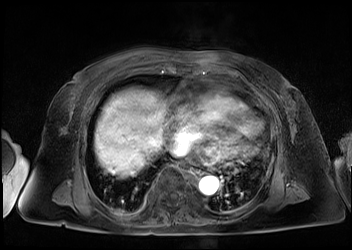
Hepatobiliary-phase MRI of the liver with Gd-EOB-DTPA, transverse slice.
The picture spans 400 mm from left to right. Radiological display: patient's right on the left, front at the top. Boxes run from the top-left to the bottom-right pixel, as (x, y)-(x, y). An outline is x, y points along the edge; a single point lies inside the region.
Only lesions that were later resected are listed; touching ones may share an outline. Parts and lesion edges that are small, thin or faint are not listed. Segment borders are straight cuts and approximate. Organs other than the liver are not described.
S4 is seen at (144, 106). S7 lies at (117, 159). S8: (117, 128).
No resected lesion lies on this slice.